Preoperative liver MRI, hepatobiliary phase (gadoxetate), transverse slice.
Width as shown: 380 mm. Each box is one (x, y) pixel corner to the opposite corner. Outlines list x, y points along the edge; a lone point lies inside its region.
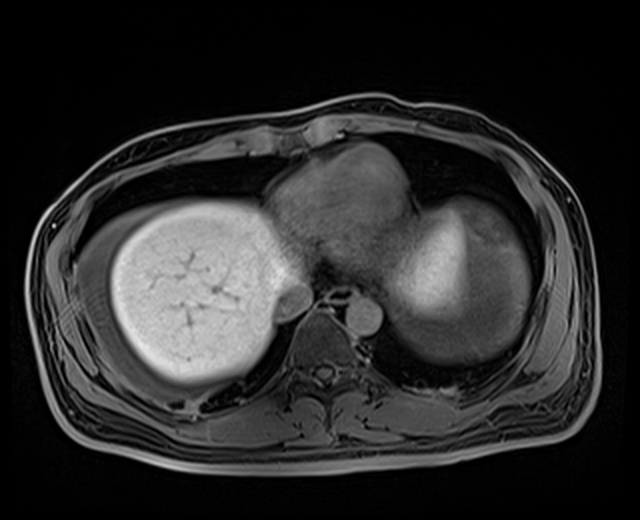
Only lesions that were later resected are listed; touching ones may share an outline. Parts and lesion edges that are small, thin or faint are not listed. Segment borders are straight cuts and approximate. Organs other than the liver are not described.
{"segment II": "(431, 280)", "segment IV": "(235, 235)", "segment VII": "(199, 352)", "segment VIII": "(161, 282)"}
No lesion that was later resected is cut by this slice.